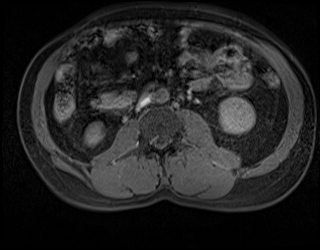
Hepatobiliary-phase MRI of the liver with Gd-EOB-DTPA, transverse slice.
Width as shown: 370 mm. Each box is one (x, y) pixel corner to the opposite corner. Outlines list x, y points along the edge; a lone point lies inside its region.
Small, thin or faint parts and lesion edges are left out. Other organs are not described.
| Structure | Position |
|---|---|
| right back muscle group (paraspinal) | (92, 155) to (157, 198) |
| left back muscle group (paraspinal) | (169, 151) to (234, 198) |